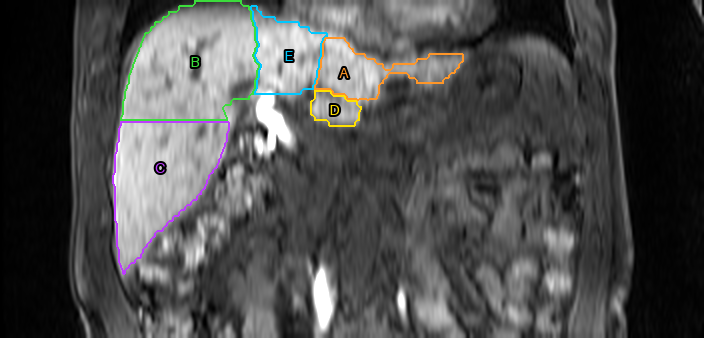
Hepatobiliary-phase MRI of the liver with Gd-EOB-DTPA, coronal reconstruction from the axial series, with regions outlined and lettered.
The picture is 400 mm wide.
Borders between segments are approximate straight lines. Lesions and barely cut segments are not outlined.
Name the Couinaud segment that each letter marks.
A: segment II
B: segment VIII
C: segment V
D: segment I
E: segment IV